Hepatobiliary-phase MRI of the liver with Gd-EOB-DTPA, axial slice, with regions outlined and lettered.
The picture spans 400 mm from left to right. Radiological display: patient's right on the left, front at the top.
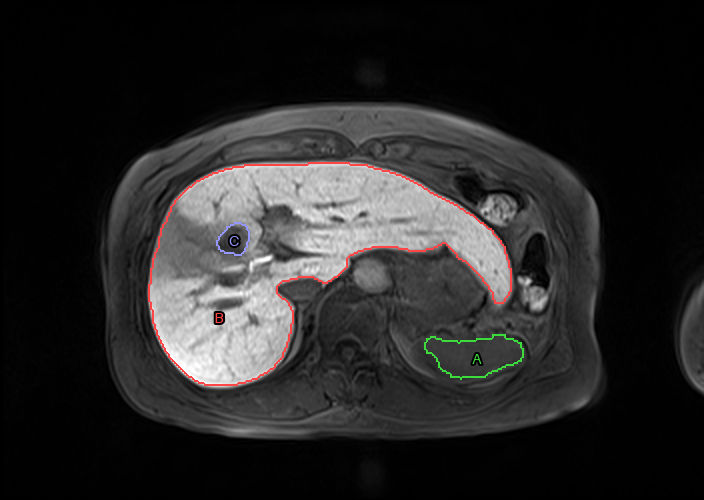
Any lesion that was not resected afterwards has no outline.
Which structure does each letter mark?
A: spleen
B: liver
C: lesion (later resected)